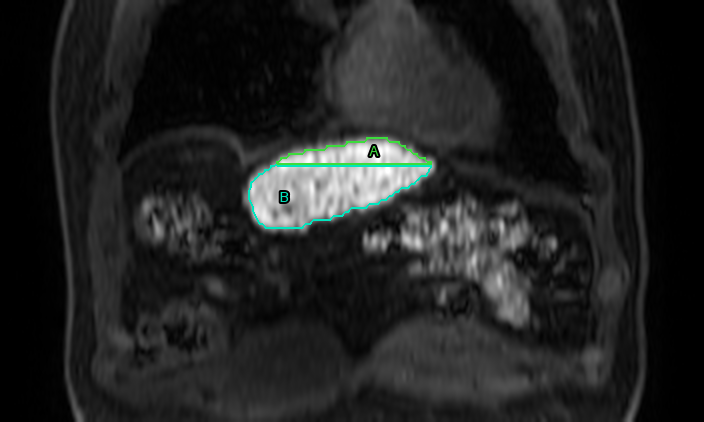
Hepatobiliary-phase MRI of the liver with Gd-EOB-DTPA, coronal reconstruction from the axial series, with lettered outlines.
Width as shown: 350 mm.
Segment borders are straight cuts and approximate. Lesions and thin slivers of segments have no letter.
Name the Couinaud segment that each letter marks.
A: Couinaud segment II
B: Couinaud segment III